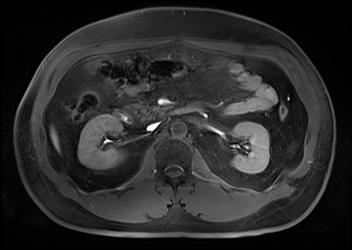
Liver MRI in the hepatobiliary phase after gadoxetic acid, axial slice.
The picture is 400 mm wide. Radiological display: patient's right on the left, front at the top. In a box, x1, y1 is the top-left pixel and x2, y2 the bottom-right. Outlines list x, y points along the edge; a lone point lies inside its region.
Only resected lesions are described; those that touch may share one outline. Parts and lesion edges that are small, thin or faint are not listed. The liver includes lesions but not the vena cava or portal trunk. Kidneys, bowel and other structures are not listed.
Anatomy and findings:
- Liver: outline 51,127 53,128 53,129 55,131 55,133 56,134 56,140 57,141 57,143 58,144 58,148 60,150 59,152 58,152 56,150 56,149 54,147 53,142 51,139 51,137 50,136 50,128
- Spleen: outline 291,142 293,142 294,143 296,143 297,144 297,149 295,151 294,153 292,154 292,155 288,152 289,144
- Right back muscle group (paraspinal): outline 147,184 170,187 172,192 169,211 159,217 148,215 148,222 114,220 100,213 93,204 92,200 97,197 120,197
- Left back muscle group (paraspinal): outline 199,182 217,185 226,192 237,191 248,193 258,199 257,205 248,214 238,216 236,218 228,220 204,219 201,214 194,214 189,211 186,204 179,197 179,192 182,187 194,187
No resected lesion lies on this slice.